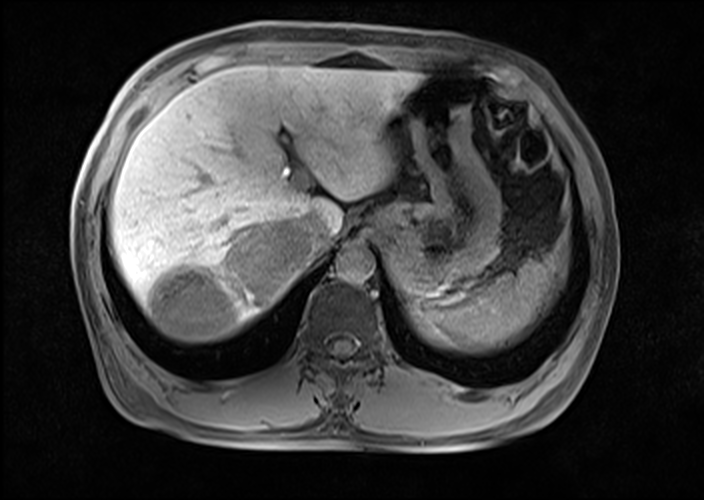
Gadoxetic acid (Gd-EOB-DTPA) enhanced liver MRI, hepatobiliary phase, transverse slice.
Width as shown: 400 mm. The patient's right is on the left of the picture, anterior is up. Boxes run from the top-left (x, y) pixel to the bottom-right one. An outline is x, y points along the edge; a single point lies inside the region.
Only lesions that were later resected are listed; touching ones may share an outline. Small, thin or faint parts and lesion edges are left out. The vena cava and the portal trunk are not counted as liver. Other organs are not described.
Findings:
- Liver: outline 240,66 415,72 425,79 383,120 379,137 391,169 361,197 332,195 302,157 296,136 283,125 277,130 287,189 337,202 341,227 330,231 315,213 290,219 313,224 318,238 329,238 329,249 231,333 186,341 164,333 126,281 112,233 114,196 138,134 190,86
- Spleen: outline 530,260 541,262 547,270 545,293 529,321 522,323 511,335 494,339 493,343 466,343 463,337 440,327 432,319 436,308 471,306 500,281 502,274 509,272 519,276 522,264
- Hepatic lesion: outline 288,222 313,224 317,249 311,263 287,280 269,307 250,309 239,323 211,341 174,337 152,319 148,292 164,270 186,262 223,264 226,250 252,228; longest diameter 106 mm here; hypointense to the surrounding liver